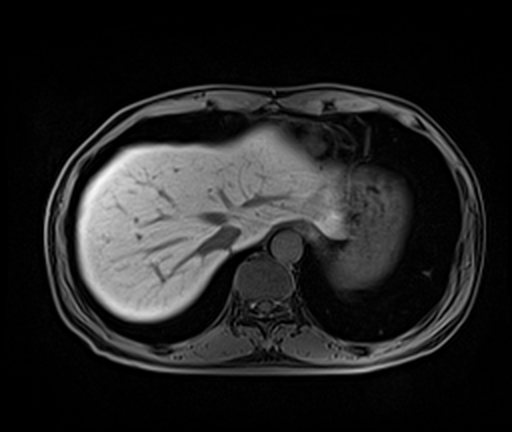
Liver MRI in the hepatobiliary phase after gadoxetic acid, axial image.
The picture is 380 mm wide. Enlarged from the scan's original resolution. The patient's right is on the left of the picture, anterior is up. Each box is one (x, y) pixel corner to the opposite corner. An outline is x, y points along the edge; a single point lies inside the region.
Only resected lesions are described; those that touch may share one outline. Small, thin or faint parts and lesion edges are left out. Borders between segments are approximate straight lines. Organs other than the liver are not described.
Segment 1 lies at outline 236,220 251,220 269,229 255,243 246,245 241,249 234,249 234,242 238,239 240,233 238,228 232,225. Segment 2: outline 260,128 275,130 318,168 337,170 341,180 343,224 343,233 339,237 326,235 313,221 301,217 278,221 271,227 251,219 234,219 220,180 210,163 206,146 225,146. Segment 4: outline 154,144 205,146 209,163 219,180 235,221 226,223 98,177 100,172 124,150. Segment 7 is seen at outline 194,250 223,250 225,257 211,272 199,293 187,305 171,315 159,319 122,317 102,303 90,287 92,284. Segment 8 occupies outline 96,178 219,220 221,225 199,249 88,285 82,273 78,253 78,218 82,198.
No resected lesion lies on this slice.